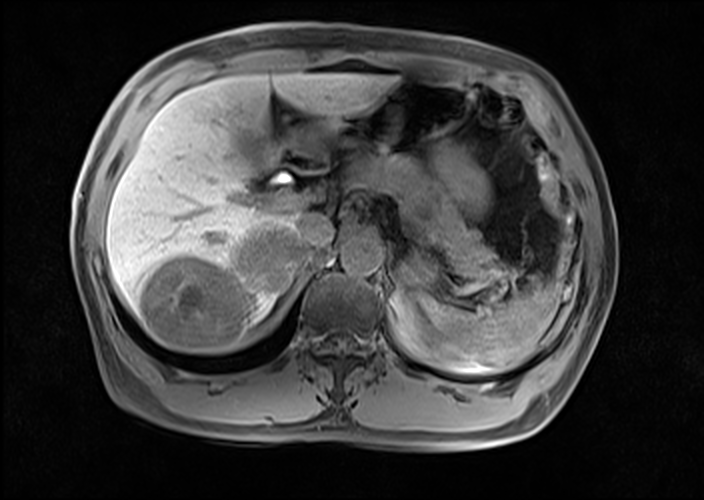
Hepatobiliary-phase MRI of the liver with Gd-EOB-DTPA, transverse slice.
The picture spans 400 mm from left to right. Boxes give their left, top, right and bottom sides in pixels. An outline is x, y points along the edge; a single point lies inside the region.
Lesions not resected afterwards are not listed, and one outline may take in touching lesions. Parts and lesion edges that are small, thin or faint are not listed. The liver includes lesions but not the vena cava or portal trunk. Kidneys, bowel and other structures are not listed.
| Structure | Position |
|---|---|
| liver | outline (254, 74) (373, 74) (399, 76) (399, 81) (369, 107) (337, 121) (296, 107) (271, 86) (267, 139) (275, 157) (271, 163) (249, 162) (251, 175) (237, 203) (289, 218) (311, 246) (311, 261) (233, 345) (211, 351) (168, 347) (150, 335) (114, 277) (108, 255) (110, 204) (148, 124) (168, 102) (214, 80) |
| spleen | outline (546, 290) (555, 292) (547, 323) (535, 341) (509, 361) (474, 359) (444, 329) (476, 316) (485, 320) (498, 306) (509, 306) (514, 300) (536, 292) (539, 296) |
| right paraspinal muscle group | outline (286, 364) (306, 382) (312, 381) (310, 370) (316, 366) (329, 370) (329, 385) (321, 399) (315, 398) (319, 405) (313, 411) (297, 417) (220, 417) (190, 411) (170, 397) (172, 386) (217, 394) |
| left paraspinal muscle group | outline (354, 366) (367, 372) (364, 386) (375, 384) (391, 372) (430, 392) (445, 394) (456, 402) (485, 398) (501, 400) (503, 405) (495, 415) (467, 423) (358, 421) (348, 413) (354, 402) (350, 399) (350, 390) (342, 385) (348, 370) |
| liver lesion | outline (264, 222) (277, 222) (297, 232) (303, 255) (291, 272) (287, 289) (270, 297) (255, 323) (229, 345) (200, 351) (170, 347) (156, 341) (138, 313) (138, 302) (150, 274) (176, 256) (199, 256) (216, 264) (227, 264) (232, 242); measuring 102 mm on this slice; darker than the surrounding parenchyma |